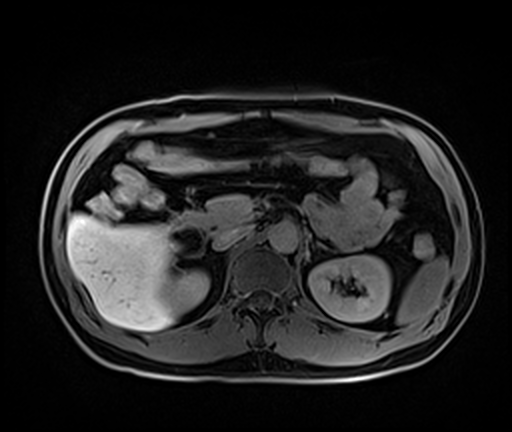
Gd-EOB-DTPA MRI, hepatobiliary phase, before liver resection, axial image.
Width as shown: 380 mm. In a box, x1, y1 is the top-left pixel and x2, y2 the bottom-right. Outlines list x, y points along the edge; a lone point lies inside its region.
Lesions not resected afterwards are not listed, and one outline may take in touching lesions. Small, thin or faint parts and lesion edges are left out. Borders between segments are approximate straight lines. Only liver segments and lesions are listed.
{"segment V (right anterior section, inferior)": "outline 78,214 85,214 98,222 107,222 114,226 163,226 173,244 173,261 88,273 82,277 74,271 66,251 68,224", "segment VI (right posterior section, inferior)": "x1=86 y1=262 x2=175 y2=331"}
No resected lesion lies on this slice.